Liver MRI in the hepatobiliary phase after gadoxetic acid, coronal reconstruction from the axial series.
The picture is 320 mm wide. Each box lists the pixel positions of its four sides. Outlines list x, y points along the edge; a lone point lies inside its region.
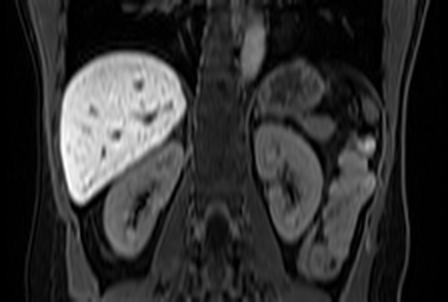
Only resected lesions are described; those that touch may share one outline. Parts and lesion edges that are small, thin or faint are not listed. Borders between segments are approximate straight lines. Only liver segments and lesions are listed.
Segment VI is seen at outline (62, 117) (178, 117) (179, 120) (169, 131) (169, 137) (145, 150) (139, 158) (128, 163) (116, 175) (111, 175) (87, 200) (74, 200) (68, 187) (60, 149). Segment VII is seen at outline (113, 50) (138, 50) (141, 55) (151, 55) (153, 59) (159, 59) (170, 67) (179, 80) (185, 101) (181, 116) (62, 116) (62, 101) (70, 80) (92, 59) (110, 55).